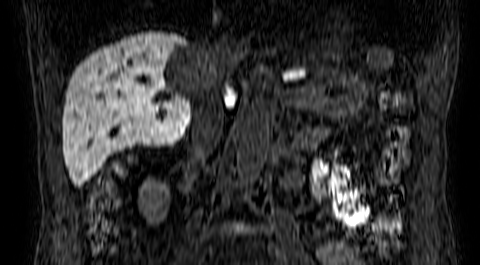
Liver MRI in the hepatobiliary phase after gadoxetic acid, coronal reformatted image.
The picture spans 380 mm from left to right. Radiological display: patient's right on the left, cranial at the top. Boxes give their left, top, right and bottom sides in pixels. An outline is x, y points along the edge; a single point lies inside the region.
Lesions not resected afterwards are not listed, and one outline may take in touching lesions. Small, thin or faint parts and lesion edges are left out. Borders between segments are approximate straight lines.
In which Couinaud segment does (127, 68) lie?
Segment VIII (right anterior section, superior).
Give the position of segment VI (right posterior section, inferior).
Outline (156, 96) (190, 96) (188, 98) (189, 101) (188, 118) (187, 115) (185, 115) (184, 113) (180, 113) (179, 110) (174, 110) (173, 108) (168, 108) (167, 103) (164, 100) (162, 100) (161, 97) (156, 97).
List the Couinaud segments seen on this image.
Segments I, II, V, VI, VII and VIII.
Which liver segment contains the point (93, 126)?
Segment V (right anterior section, inferior).
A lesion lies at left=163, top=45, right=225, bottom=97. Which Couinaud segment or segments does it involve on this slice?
Segment VII.